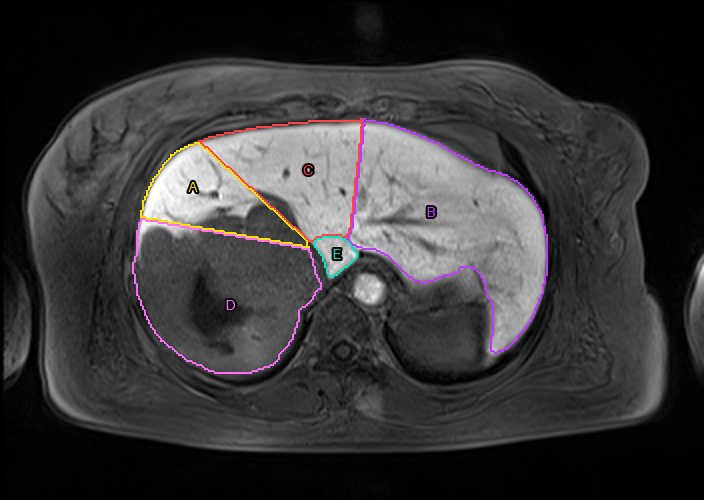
Liver MRI in the hepatobiliary phase after gadoxetic acid, axial slice, with lettered outlines.
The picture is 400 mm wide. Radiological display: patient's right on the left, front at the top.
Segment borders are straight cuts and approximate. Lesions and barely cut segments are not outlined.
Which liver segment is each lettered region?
A: segment 8
B: segment 2
C: segment 4
D: segment 7
E: segment 1